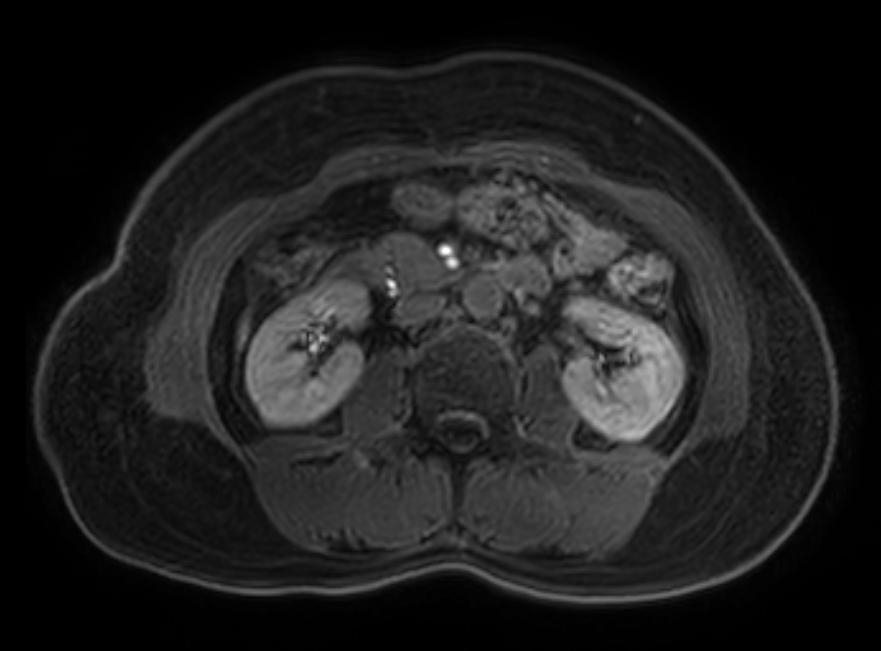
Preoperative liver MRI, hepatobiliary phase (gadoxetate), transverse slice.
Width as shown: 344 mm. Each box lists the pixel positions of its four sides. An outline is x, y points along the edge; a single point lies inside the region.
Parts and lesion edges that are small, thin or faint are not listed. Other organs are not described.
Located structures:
- Right paraspinal muscle group (erector spinae): left=253, top=448, right=452, bottom=550
- Left paraspinal muscle group (erector spinae): left=459, top=462, right=654, bottom=552